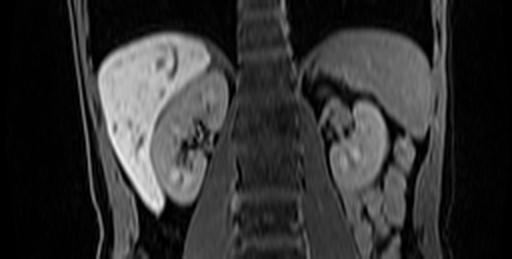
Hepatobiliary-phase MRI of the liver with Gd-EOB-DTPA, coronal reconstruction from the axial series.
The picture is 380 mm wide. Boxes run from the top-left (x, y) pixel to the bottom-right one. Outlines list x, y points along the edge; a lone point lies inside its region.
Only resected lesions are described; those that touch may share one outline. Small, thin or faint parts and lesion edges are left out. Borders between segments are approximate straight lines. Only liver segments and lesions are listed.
{"S6": "(102, 97) to (167, 209)", "S7": "(98, 32) to (209, 96)"}
This slice passes through no resected lesion.